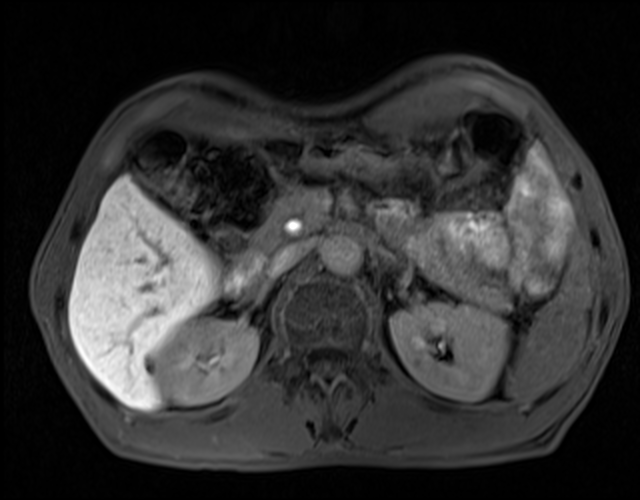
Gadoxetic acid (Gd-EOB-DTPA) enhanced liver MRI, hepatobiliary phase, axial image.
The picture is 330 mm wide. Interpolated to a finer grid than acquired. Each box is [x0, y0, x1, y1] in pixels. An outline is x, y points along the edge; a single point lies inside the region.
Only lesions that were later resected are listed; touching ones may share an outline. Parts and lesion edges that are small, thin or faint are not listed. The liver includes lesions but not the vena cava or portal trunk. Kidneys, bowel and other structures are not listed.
Liver: [66, 174, 219, 413]. Spleen: [508, 300, 585, 399]. The right paraspinal muscle group (erector spinae) lies at (264, 423). Left paraspinal muscle group (erector spinae): (393, 419).
No lesion that was later resected is cut by this slice.